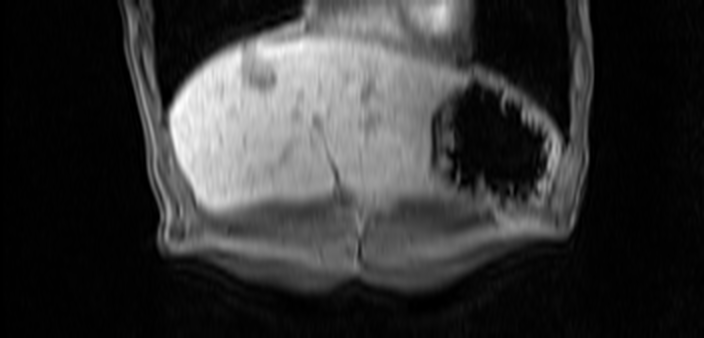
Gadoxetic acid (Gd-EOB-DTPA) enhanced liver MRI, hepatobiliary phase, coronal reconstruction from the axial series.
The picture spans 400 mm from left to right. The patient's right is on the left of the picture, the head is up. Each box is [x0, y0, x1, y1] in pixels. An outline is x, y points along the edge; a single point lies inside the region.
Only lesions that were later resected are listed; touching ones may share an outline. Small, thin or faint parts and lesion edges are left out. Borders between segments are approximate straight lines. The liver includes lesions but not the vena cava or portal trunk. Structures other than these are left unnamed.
The liver is seen at [166, 37, 451, 210]. The focal liver lesion occupies [248, 69, 277, 94], lying in segment IV, 18 mm across on this slice, hypointense to the surrounding liver.